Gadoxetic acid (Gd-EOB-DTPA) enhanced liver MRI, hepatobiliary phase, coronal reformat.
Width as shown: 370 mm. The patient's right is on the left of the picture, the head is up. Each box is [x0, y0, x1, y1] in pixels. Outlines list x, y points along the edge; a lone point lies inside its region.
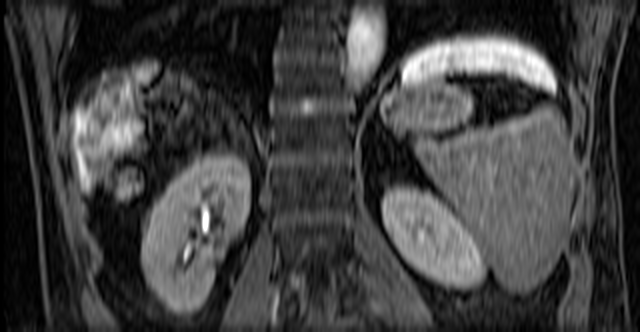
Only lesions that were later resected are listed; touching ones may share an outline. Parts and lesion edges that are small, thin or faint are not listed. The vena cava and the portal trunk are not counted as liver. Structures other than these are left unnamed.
Liver: [402, 42, 555, 87]. Spleen: [418, 109, 573, 289].
No resected lesion lies on this slice.